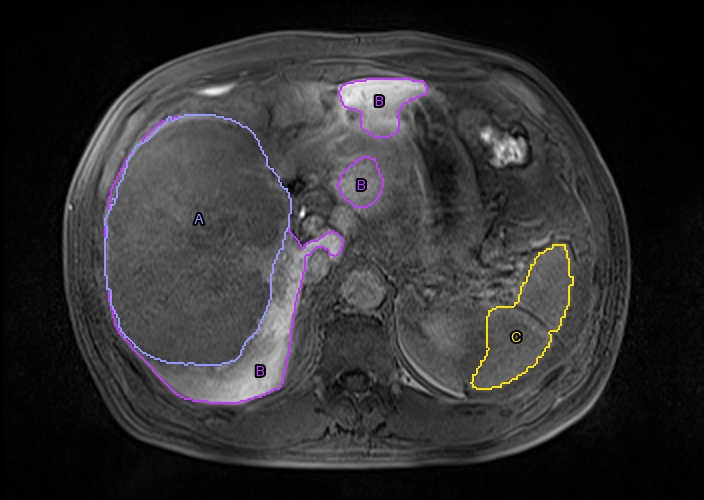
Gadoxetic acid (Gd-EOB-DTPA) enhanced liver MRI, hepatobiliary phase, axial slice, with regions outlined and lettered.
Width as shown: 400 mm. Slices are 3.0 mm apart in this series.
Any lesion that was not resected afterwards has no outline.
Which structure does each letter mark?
A: focal liver lesion (later resected)
B: liver
C: spleen